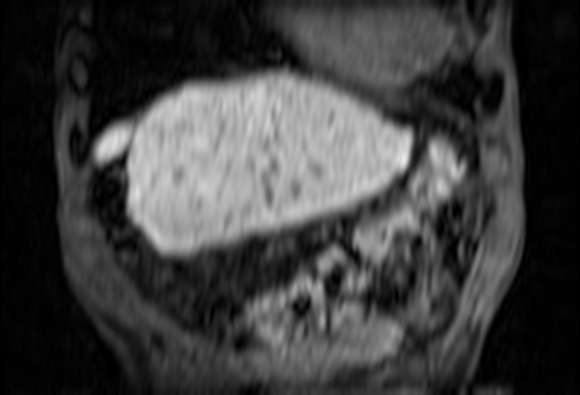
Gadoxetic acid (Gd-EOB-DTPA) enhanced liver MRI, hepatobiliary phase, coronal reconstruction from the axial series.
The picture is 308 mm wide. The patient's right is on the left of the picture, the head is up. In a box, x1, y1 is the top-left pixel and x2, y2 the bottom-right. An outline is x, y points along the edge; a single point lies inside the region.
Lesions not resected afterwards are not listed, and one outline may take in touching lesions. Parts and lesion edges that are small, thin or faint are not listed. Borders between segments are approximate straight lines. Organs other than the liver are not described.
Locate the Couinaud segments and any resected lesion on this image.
S2 lies at outline 273,72 286,72 289,79 314,79 317,86 346,92 349,99 368,105 389,125 404,125 409,143 144,143 174,123 198,86 238,86 241,79 270,79. S3 occupies outline 143,144 407,145 407,156 382,190 355,196 340,210 319,210 300,223 275,223 272,229 243,229 220,243 197,243 190,256 165,256 128,202 128,159 132,145. S4 occupies outline 183,86 197,86 197,90 189,93 185,110 172,124 167,124 164,131 145,137 142,144 127,144 116,157 96,156 96,146 111,125 136,125 159,99 166,99 169,92 180,92.